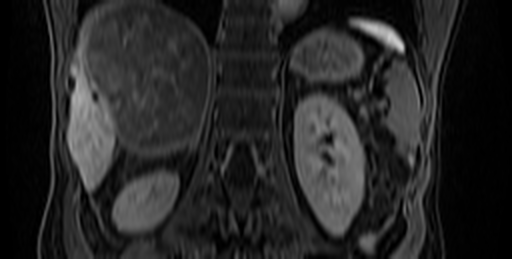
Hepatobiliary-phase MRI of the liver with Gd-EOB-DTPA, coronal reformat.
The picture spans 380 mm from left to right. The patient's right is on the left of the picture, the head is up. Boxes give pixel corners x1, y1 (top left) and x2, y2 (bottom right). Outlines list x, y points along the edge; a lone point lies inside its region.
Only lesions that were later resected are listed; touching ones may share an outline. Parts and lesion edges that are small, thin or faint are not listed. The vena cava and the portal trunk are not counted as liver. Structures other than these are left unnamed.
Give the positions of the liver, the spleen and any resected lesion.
The liver is seen at outline 104,0 159,0 163,8 182,12 203,33 213,61 209,69 213,87 196,141 168,153 129,153 123,145 116,145 99,184 86,189 68,144 74,108 68,69 82,35 82,21 and outline 351,16 366,16 368,20 378,20 380,24 390,24 392,28 398,28 399,31 395,35 400,40 407,41 403,51 396,55 398,49 389,48 387,44 381,44 372,31 360,31 358,27 350,27 352,23. The spleen is seen at outline 394,61 407,61 407,67 415,82 419,118 419,140 416,149 412,148 411,141 403,141 401,137 397,137 386,124 392,104 386,86. The lesion lies at outline 106,0 159,0 163,8 193,21 213,74 196,141 149,153 127,149 116,136 120,130 112,110 102,108 102,90 82,67 90,27 86,17, measuring 126 mm on this slice, hypointense to the surrounding liver.